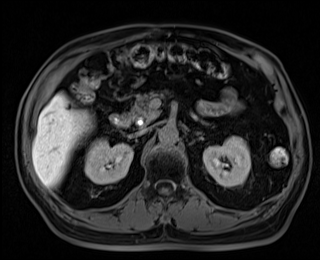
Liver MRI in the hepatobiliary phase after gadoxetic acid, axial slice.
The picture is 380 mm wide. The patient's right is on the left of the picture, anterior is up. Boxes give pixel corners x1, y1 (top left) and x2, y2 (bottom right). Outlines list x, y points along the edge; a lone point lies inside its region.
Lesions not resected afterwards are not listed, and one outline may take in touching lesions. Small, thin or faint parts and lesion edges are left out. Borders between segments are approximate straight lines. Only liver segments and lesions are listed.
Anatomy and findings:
- Segment V: (61, 126)
- Segment VI: (52, 168)
This slice passes through no resected lesion.